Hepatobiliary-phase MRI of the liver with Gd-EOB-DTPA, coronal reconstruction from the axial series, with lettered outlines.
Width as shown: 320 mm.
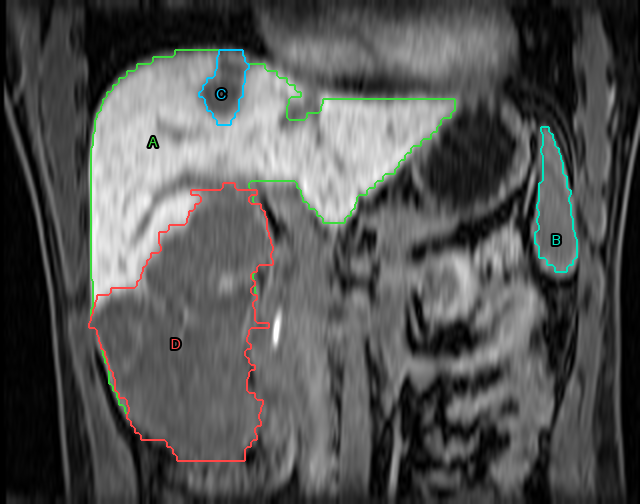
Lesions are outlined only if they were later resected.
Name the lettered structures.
A: liver
B: spleen
C: liver lesion (later resected)
D: liver lesion (later resected)